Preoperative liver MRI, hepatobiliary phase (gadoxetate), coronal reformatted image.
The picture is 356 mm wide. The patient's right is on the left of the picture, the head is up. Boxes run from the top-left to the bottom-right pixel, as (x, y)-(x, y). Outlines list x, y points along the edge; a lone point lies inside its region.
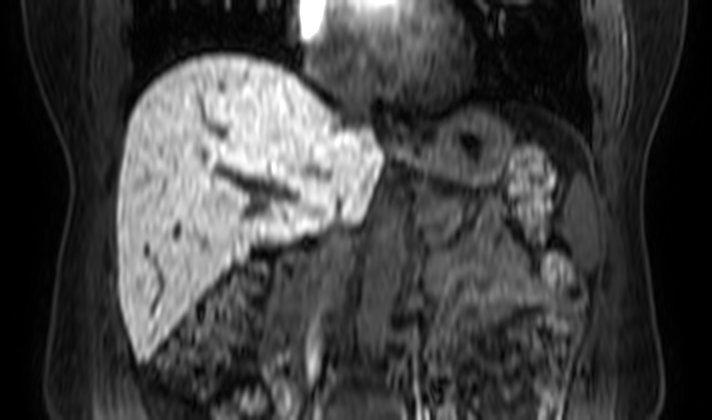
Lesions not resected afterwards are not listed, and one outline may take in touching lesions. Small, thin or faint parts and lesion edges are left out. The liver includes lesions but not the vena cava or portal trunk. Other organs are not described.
{"liver": "outline (213, 52) (254, 56) (286, 72) (329, 113) (337, 132) (368, 128) (383, 158) (365, 214) (358, 223) (333, 219) (307, 227) (288, 239) (257, 239) (242, 259) (233, 259) (181, 313) (147, 362) (139, 363) (118, 286) (116, 209) (126, 133) (136, 105) (161, 76) (187, 60)", "spleen": "outline (579, 180) (583, 181) (585, 190) (589, 193) (591, 210) (595, 213) (595, 222) (597, 225) (596, 267) (581, 267) (574, 258) (572, 245) (566, 238) (566, 205) (568, 202) (568, 193)"}
This slice passes through no resected lesion.